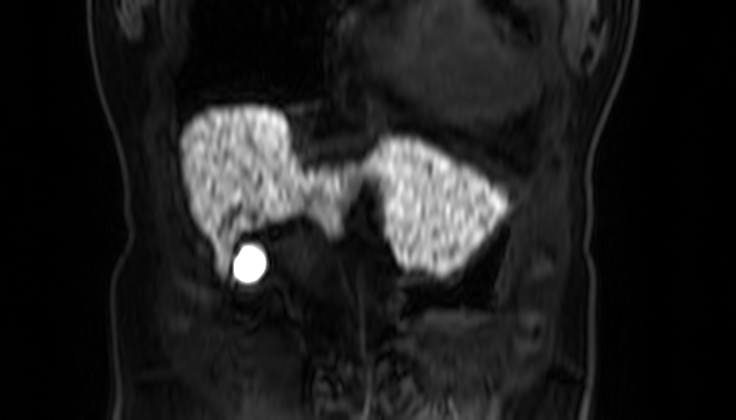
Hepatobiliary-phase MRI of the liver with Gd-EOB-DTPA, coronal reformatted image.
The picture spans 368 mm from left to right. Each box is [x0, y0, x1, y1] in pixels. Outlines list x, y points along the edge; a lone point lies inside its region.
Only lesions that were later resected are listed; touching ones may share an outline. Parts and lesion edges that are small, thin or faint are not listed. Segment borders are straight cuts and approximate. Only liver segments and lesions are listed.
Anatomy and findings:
- Segment 2: (399, 155)
- Segment 3: (441, 215)
- Segment 4: (260, 179)
- Segment 5: (211, 209)
- Segment 8: (204, 137)